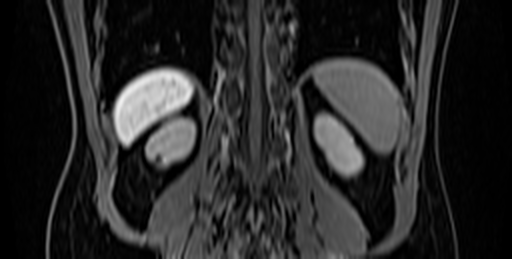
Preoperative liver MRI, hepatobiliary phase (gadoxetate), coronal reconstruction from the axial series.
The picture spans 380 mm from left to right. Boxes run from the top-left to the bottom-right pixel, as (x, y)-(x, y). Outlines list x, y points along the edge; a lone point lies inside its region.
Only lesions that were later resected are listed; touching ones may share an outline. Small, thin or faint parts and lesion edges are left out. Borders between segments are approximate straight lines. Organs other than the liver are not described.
{"S6": "outline (119, 101) (185, 101) (185, 104) (175, 112) (159, 116) (157, 120) (147, 124) (128, 145) (125, 145) (116, 132) (114, 120)", "S7": "outline (154, 69) (175, 69) (177, 73) (182, 73) (191, 86) (187, 99) (120, 100) (120, 94) (131, 81) (134, 81) (137, 77) (142, 77) (145, 73) (152, 73)"}
No lesion that was later resected is cut by this slice.